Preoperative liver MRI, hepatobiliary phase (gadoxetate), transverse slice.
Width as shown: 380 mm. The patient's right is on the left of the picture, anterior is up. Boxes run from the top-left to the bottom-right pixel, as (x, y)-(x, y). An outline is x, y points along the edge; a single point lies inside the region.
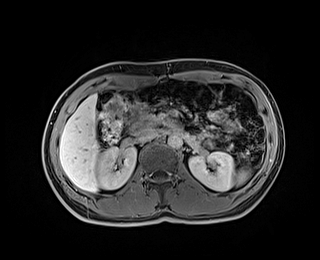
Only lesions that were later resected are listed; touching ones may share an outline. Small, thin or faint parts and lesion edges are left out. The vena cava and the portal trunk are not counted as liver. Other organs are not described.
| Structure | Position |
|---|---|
| liver | outline (94, 94) (98, 95) (95, 105) (93, 126) (95, 142) (97, 146) (97, 152) (94, 158) (94, 175) (98, 190) (89, 191) (73, 183) (65, 172) (60, 160) (60, 142) (63, 131) (70, 117) (82, 102) |
| spleen | outline (242, 170) (247, 170) (249, 172) (249, 175) (248, 176) (248, 177) (243, 182) (243, 184) (242, 185) (238, 185) (237, 184) (237, 182) (238, 181) (238, 175) (239, 174) (240, 171) (241, 171) |
| right back muscle group (paraspinal) | outline (138, 186) (140, 186) (145, 191) (155, 190) (158, 193) (158, 200) (154, 206) (153, 212) (149, 214) (136, 215) (117, 214) (107, 212) (98, 207) (97, 202) (101, 198) (116, 199) |
| left back muscle group (paraspinal) | outline (180, 185) (190, 188) (208, 197) (228, 198) (229, 204) (225, 208) (202, 213) (189, 214) (174, 211) (165, 199) (165, 191) (168, 188) (175, 189) |
No lesion that was later resected is cut by this slice.